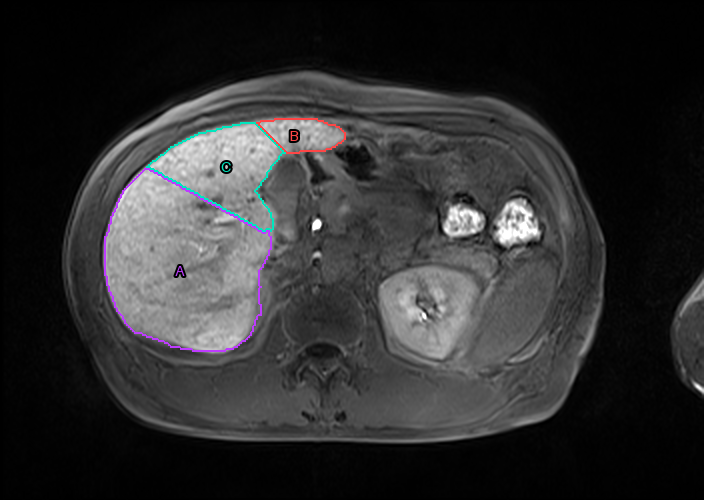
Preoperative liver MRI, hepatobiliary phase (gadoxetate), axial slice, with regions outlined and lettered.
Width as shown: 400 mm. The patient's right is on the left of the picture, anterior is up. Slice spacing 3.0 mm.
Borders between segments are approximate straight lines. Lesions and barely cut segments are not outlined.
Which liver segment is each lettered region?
A: segment VI
B: segment IV
C: segment V